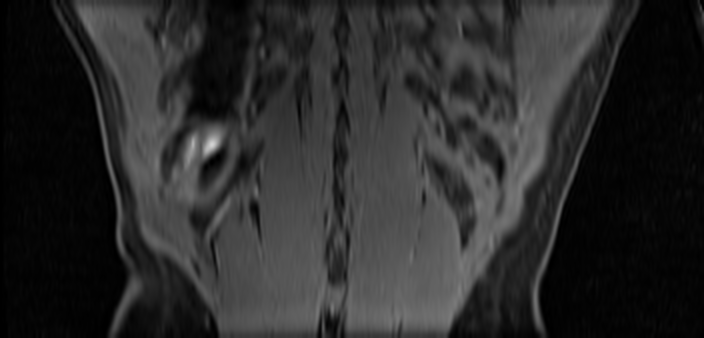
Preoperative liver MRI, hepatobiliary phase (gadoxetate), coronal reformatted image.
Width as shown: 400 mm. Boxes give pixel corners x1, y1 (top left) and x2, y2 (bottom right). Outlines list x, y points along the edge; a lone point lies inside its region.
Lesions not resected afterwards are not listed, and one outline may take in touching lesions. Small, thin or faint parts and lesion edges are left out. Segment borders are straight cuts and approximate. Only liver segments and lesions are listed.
Segment VI lies at (196, 146).